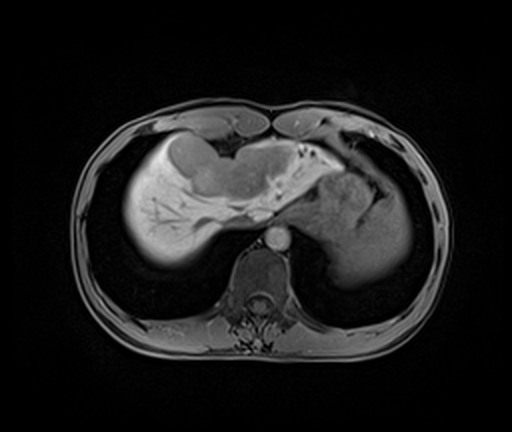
Hepatobiliary-phase MRI of the liver with Gd-EOB-DTPA, axial slice.
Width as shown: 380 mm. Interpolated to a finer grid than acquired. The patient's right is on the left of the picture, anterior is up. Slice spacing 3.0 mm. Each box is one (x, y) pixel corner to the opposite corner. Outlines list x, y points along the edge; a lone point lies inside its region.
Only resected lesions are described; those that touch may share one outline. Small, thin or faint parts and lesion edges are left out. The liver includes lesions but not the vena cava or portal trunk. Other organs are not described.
The liver occupies (126, 136) to (339, 261). The spleen occupies (340, 198) to (407, 281). The liver lesion occupies (166, 136) to (293, 199), measuring 95 mm on this slice, darker than the surrounding parenchyma.